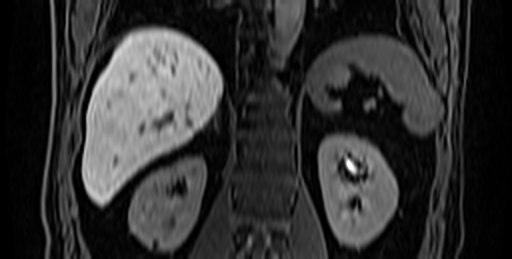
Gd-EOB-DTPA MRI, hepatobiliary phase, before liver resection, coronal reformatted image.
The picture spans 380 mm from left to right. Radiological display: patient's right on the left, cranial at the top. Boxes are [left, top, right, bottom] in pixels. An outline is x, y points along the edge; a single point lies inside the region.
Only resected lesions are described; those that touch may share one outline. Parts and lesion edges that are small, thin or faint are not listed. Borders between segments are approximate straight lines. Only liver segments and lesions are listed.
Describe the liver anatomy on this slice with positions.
S5 lies at outline 87,113 118,113 122,125 130,125 135,134 153,138 165,146 165,152 143,165 134,177 129,177 107,205 96,205 88,197 82,176 80,159 86,152. S6 occupies outline 121,113 164,113 162,121 173,121 175,113 206,113 207,128 199,128 196,133 192,133 191,140 184,141 178,149 166,149 163,141 143,137 141,133 135,133 130,124 122,124. S7 occupies outline 133,28 178,28 213,57 223,82 215,112 124,112 122,102 130,91 126,86 136,83 138,69 132,57 116,45 124,33. S8: outline 115,48 131,57 137,69 135,83 125,86 129,91 121,102 123,112 88,112 94,86 106,65 110,63.
No resected lesion lies on this slice.